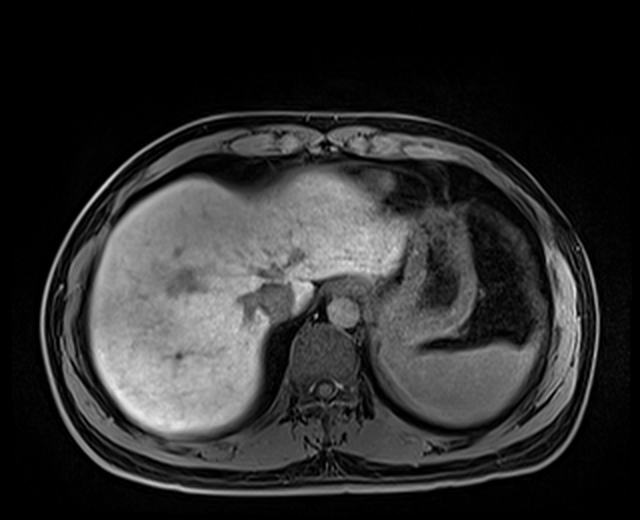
Gadoxetic acid (Gd-EOB-DTPA) enhanced liver MRI, hepatobiliary phase, transverse slice.
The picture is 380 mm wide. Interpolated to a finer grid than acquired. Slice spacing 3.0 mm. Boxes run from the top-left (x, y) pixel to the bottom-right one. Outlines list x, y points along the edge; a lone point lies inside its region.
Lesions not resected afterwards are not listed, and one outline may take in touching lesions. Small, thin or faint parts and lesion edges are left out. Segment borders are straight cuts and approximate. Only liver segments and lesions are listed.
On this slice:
- Segment I: outline 290,278 309,280 313,284 313,293 311,294 311,297 299,309 294,307 294,294 292,293 292,288 288,283
- Segment II: outline 318,172 327,172 349,182 373,202 375,211 382,218 405,224 407,233 403,247 391,271 379,275 336,273 313,281 290,277 290,244 280,190 300,176
- Segment IV: outline 188,178 211,180 244,196 279,192 289,244 289,279 264,277 140,207 152,194
- Segment VII: outline 256,304 267,316 267,327 259,344 257,387 245,409 223,425 181,431 150,427 122,407 100,375 92,336
- Segment VIII: outline 136,206 267,278 255,290 255,305 92,335 92,296 104,250 116,226
- Lesion: outline 200,262 213,262 217,266 213,273 206,271 199,282 211,289 207,293 195,295 182,293 177,299 170,299 162,289 164,282 171,280 178,270 186,266 195,266; located in segment VIII; longest diameter 36 mm here; hypointense relative to the liver